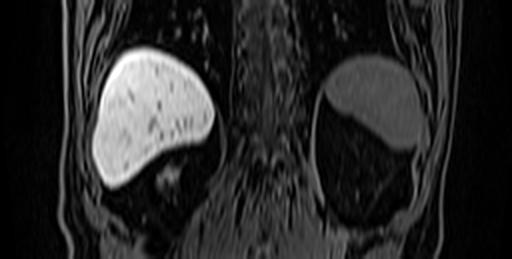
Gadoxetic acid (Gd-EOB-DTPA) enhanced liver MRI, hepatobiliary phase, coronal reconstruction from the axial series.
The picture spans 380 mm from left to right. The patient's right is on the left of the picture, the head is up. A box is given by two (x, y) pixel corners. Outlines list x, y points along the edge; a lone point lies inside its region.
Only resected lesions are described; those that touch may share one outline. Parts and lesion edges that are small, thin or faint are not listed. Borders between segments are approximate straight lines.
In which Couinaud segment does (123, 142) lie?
Segment VI.
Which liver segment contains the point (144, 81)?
Segment VII.
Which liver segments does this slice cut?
Segments VI and VII.
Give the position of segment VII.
Outline (132, 49) (159, 49) (169, 57) (179, 57) (181, 61) (185, 61) (187, 67) (197, 74) (205, 86) (207, 95) (211, 98) (213, 112) (99, 113) (98, 98) (102, 95) (110, 69) (120, 59) (120, 53) (130, 53).